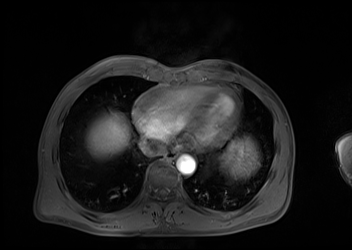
Preoperative liver MRI, hepatobiliary phase (gadoxetate): 5 axial slices through the liver, ordered from head to feet.
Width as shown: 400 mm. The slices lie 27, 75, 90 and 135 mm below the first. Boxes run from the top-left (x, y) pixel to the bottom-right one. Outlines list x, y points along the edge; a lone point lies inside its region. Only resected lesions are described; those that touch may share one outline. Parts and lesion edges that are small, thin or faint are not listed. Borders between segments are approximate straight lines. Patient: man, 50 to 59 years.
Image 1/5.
Shows S8.
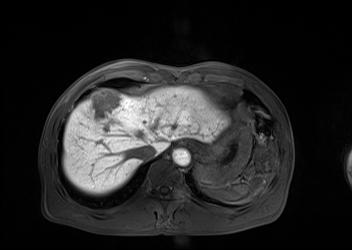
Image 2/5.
Shows S1, S2, S4, S7 and S8. Lesion at (90, 90) to (121, 121), lying in S4 and S8, longest diameter 40 mm here, hypointense relative to the liver.
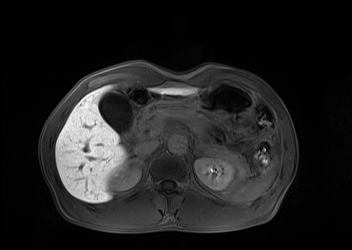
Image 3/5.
Shows S3, S4, S5 and S6.
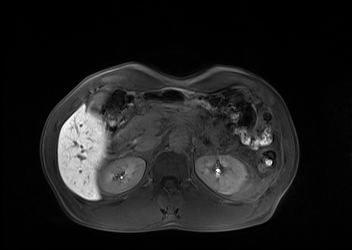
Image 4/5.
Shows S5 and S6.
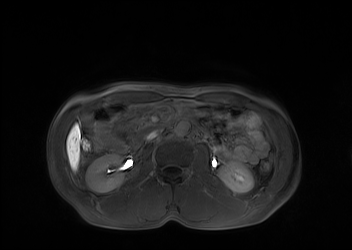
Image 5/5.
Shows the liver.
Summary: lesion in S4 and S8, up to 41 mm across; later resected. Histology of the resected specimen: hepatocellular carcinoma. Pathology of the surrounding liver: fibrosis or cirrhosis.